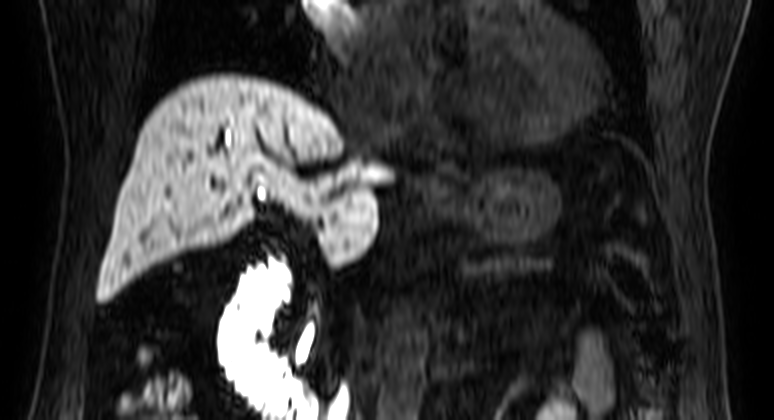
Gd-EOB-DTPA MRI, hepatobiliary phase, before liver resection, coronal reformat.
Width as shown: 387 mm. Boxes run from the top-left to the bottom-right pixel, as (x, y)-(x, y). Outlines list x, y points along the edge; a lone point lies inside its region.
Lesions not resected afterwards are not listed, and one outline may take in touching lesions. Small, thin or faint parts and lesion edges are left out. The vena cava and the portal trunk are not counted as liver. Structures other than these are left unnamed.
The liver lies at outline (211, 72) (270, 76) (299, 104) (312, 104) (325, 113) (341, 137) (345, 160) (364, 156) (386, 164) (389, 174) (371, 189) (379, 226) (362, 255) (339, 259) (324, 246) (318, 225) (288, 199) (253, 191) (255, 214) (232, 239) (185, 247) (180, 255) (155, 259) (112, 295) (99, 299) (98, 277) (142, 125) (181, 84).